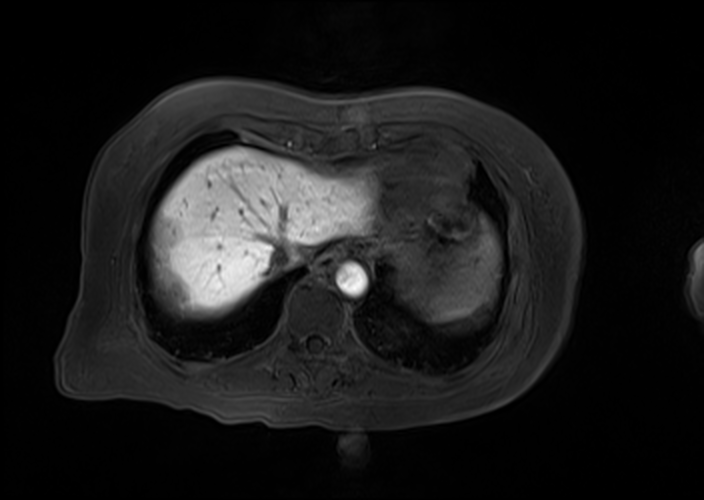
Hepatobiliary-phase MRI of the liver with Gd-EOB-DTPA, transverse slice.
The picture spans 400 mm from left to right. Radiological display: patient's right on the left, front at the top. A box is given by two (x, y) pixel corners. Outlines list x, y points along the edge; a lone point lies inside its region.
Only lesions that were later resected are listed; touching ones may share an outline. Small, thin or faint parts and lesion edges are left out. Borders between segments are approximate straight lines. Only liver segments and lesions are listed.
Segment 2: outline (288, 164) (301, 166) (322, 180) (359, 184) (373, 206) (373, 219) (367, 233) (330, 237) (315, 245) (286, 241). Segment 4 occupies outline (228, 148) (257, 150) (287, 162) (281, 239) (272, 241) (184, 175) (194, 162). Segment 7: outline (256, 278) (257, 281) (251, 291) (238, 299) (233, 307) (224, 311) (221, 315) (196, 317) (220, 300) (233, 294) (236, 290) (253, 282). Segment 8 is seen at outline (182, 176) (273, 242) (273, 253) (263, 275) (195, 317) (178, 311) (175, 305) (166, 305) (160, 299) (152, 275) (154, 218) (168, 192). The liver lesion lies at outline (158, 252) (163, 260) (165, 275) (172, 280) (183, 280) (185, 282) (185, 299) (173, 307) (166, 305) (160, 299) (158, 286) (152, 275) (152, 258), in segment 8, measuring 32 mm on this slice, hypointense to the surrounding liver.